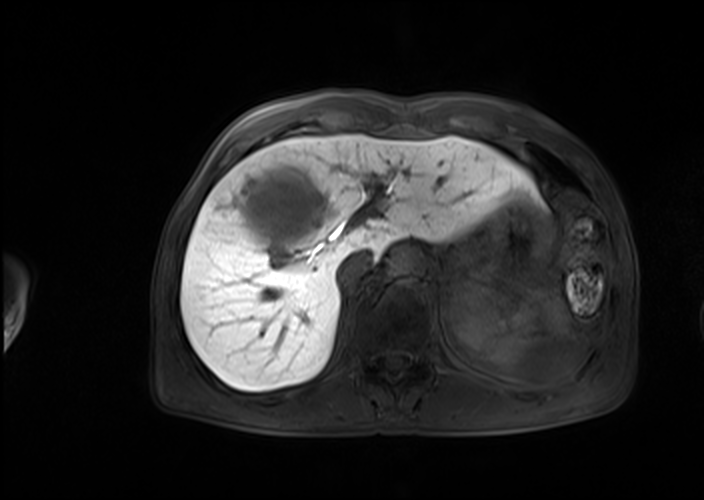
Hepatobiliary-phase MRI of the liver with Gd-EOB-DTPA, transverse slice.
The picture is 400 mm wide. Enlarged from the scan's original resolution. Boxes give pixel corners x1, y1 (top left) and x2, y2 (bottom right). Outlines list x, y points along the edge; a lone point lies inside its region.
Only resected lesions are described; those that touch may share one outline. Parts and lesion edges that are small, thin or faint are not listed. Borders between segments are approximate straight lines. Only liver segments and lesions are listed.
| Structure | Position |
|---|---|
| segment I (caudate lobe) | outline 370,218 387,218 401,234 399,239 392,241 383,250 375,263 374,254 369,249 358,249 351,253 342,253 340,249 342,240 |
| segment II (left lateral section, superior) | outline 448,136 479,142 523,166 541,194 543,207 533,197 518,195 451,237 432,241 417,235 402,235 390,218 420,146 422,142 |
| segment IV (left medial section) | outline 358,134 374,140 421,142 389,219 386,212 390,207 390,178 385,173 370,173 365,178 363,203 347,216 347,221 334,225 254,155 262,148 292,138 |
| segment VII (right posterior section, superior) | outline 332,274 335,274 339,292 333,343 323,367 309,379 273,389 240,389 226,383 194,349 184,323 186,320 |
| segment VIII (right anterior section, superior) | outline 252,154 333,224 325,241 339,244 341,253 347,255 331,275 184,321 182,274 198,218 216,186 |
| liver lesion | outline 284,164 303,166 327,190 335,206 323,233 303,243 276,243 256,237 240,209 242,186 254,176 263,176; lying in segment VIII with extension into segment IV; measuring 55 mm on this slice; darker than the surrounding parenchyma |